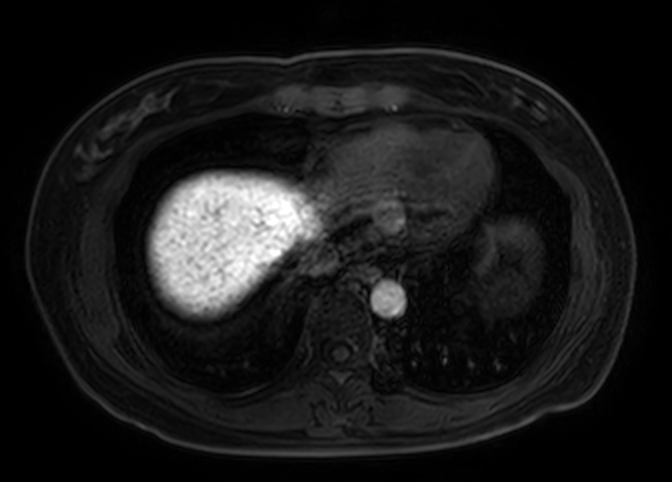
Hepatobiliary-phase MRI of the liver with Gd-EOB-DTPA: 6 axial images, cranial to caudal.
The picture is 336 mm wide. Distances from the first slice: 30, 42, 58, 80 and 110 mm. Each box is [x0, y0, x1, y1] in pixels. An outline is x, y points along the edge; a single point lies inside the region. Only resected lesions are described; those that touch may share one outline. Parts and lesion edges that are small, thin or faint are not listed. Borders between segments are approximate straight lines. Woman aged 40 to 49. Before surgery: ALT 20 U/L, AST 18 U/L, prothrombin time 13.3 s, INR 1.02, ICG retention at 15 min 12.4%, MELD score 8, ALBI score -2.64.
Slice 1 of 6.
Seen here: segments IV, VII and VIII.
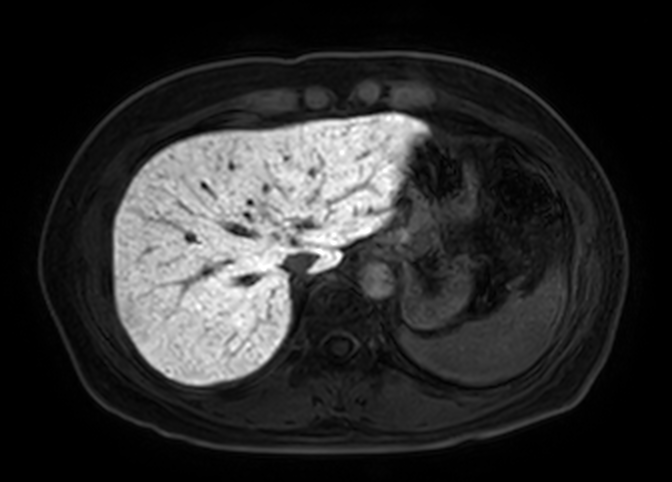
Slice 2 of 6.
Seen here: segments I, II, IV, VII and VIII.
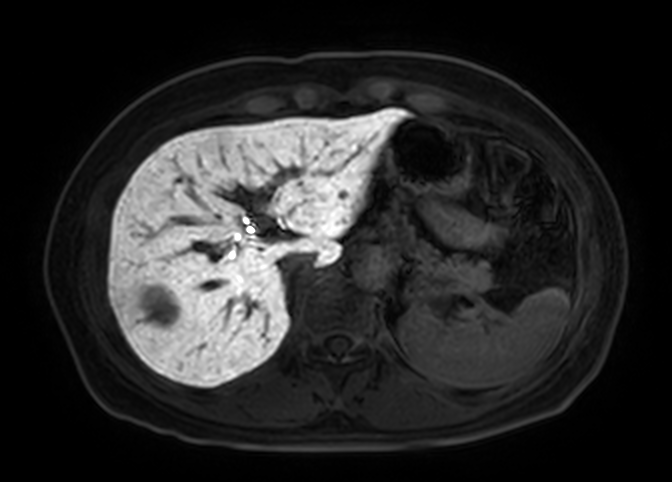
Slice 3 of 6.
Seen here: segments I, III, IV, VII and VIII. Focal liver lesion at [140, 284, 179, 325], lying in segment VII, extending into segment VIII, measuring 22 mm on this slice, hypointense to the surrounding liver.
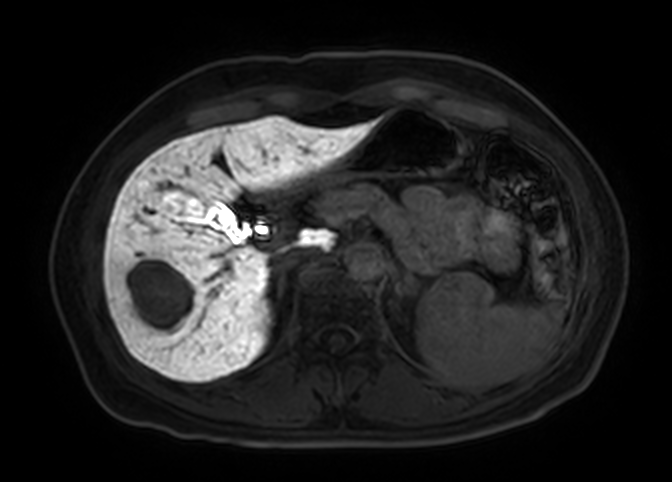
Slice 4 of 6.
Seen here: segments I, III, IV, V and VI. Focal liver lesion at [124, 258, 195, 331], located in segment VI, partly also segment V, measuring 41 mm on this slice, hypointense to the surrounding liver.
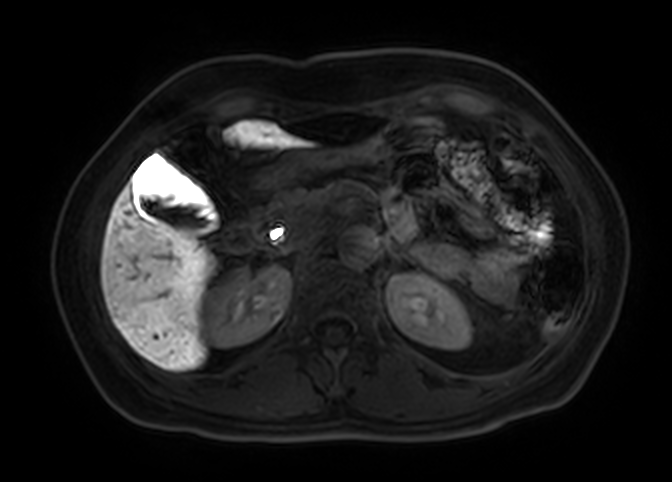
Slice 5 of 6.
Seen here: segments III, V and VI.
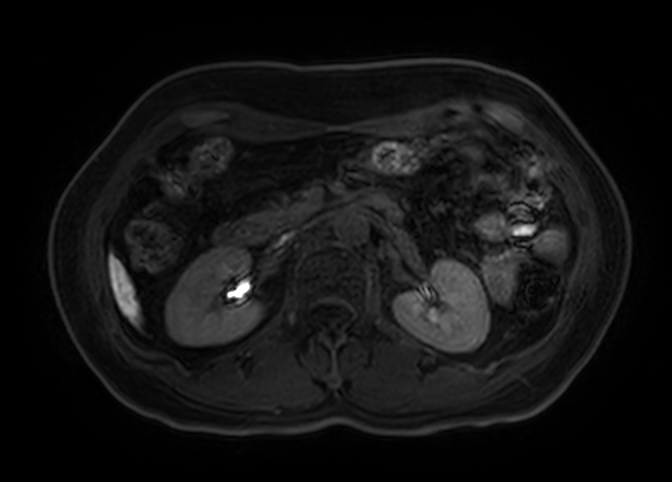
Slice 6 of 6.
Seen here: segment VI.
Overall: focal liver lesion in segment VI with extension into segment V, up to 41 mm across; later resected. Pathology after resection: hepatocellular carcinoma. Pathology of the surrounding liver: hepatitis.
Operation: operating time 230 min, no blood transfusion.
No post-hepatectomy liver failure of grade B or C was recorded.